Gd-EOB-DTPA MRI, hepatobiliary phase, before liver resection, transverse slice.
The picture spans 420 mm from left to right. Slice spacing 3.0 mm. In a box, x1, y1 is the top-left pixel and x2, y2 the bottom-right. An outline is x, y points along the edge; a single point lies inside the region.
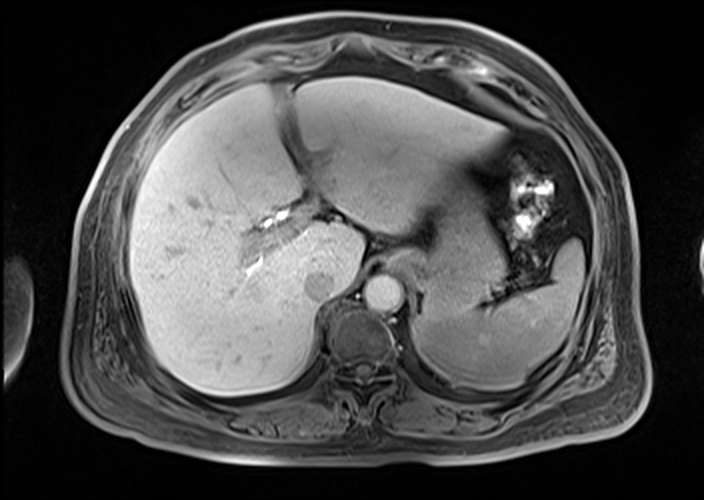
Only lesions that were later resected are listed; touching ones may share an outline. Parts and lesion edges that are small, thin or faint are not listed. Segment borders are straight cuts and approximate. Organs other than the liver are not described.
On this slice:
- Segment I: x1=298 y1=220 x2=363 y2=291
- Segment II: x1=296 y1=78 x2=503 y2=233
- Segment IV: outline 252,84 283,86 295,92 295,123 288,123 283,128 281,141 293,173 299,180 299,199 278,205 269,215 264,215 176,131 196,112
- Segment V: outline 174,132 191,144 280,232 290,238 297,236 313,266 303,282 303,289 140,313 128,259 134,204 152,158
- Segment VI: outline 296,290 303,290 307,299 315,302 313,341 305,363 295,377 277,389 261,393 214,395 184,383 170,373 156,355 142,319 142,314
No resected lesion lies on this slice.